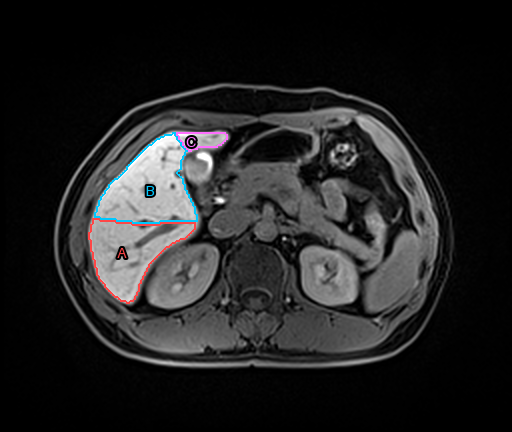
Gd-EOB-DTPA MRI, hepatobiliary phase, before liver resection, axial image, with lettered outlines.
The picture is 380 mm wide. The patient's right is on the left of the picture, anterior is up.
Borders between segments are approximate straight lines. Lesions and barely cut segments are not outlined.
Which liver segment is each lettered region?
A: S6
B: S5
C: S4